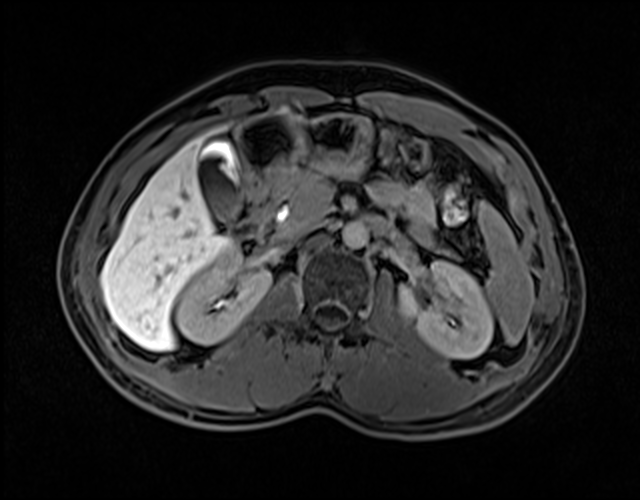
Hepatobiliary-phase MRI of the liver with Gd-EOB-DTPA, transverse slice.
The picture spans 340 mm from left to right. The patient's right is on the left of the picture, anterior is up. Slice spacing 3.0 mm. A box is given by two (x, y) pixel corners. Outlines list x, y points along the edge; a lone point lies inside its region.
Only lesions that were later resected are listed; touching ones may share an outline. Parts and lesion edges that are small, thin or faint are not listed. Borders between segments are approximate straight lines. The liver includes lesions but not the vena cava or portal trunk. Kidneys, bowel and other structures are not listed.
Liver: outline (188, 144) (197, 146) (197, 185) (213, 231) (225, 245) (196, 269) (175, 294) (169, 308) (173, 345) (169, 349) (150, 349) (132, 339) (114, 321) (102, 287) (102, 272) (130, 208) (150, 178). The spleen is seen at outline (482, 204) (487, 204) (507, 228) (519, 248) (531, 282) (531, 309) (519, 339) (513, 343) (506, 341) (500, 314) (496, 313) (488, 291) (488, 278) (494, 273) (494, 260) (490, 255) (488, 236) (480, 225). The right paraspinal muscle group occupies (152, 334)-(317, 411). The left paraspinal muscle group is seen at (336, 344)-(495, 417).
No lesion that was later resected is cut by this slice.